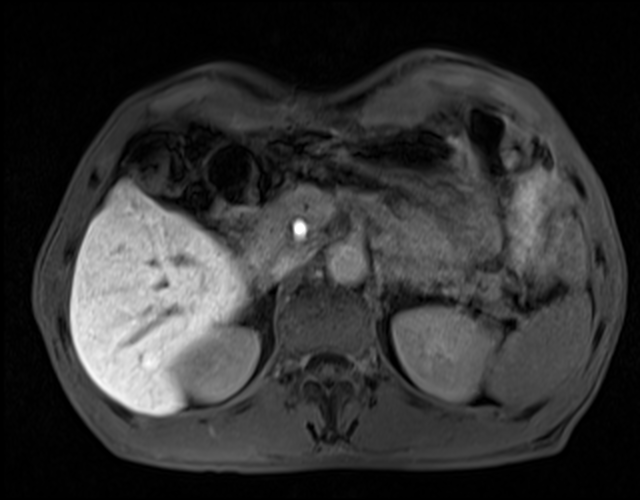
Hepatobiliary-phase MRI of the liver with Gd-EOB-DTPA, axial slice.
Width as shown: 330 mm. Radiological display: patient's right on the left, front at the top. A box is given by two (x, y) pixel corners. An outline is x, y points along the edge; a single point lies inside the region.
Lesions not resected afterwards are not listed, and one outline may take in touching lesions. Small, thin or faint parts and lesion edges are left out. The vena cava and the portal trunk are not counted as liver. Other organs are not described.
Liver: (68, 178)-(245, 417). Spleen: (490, 296)-(589, 407). The right paraspinal muscle group (erector spinae) lies at (266, 427). The left paraspinal muscle group (erector spinae) is seen at (390, 425).